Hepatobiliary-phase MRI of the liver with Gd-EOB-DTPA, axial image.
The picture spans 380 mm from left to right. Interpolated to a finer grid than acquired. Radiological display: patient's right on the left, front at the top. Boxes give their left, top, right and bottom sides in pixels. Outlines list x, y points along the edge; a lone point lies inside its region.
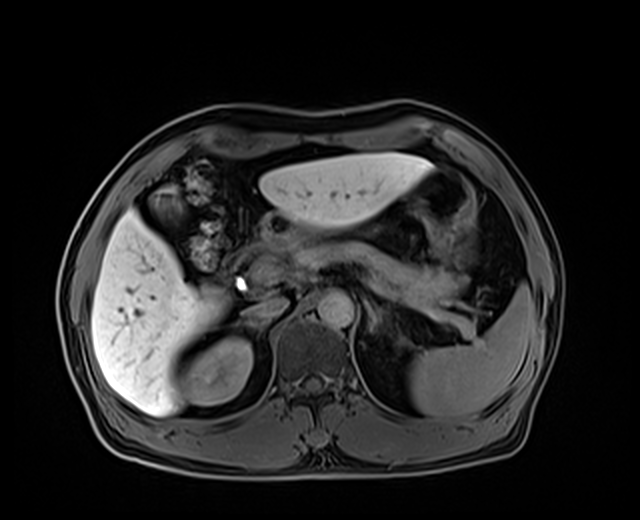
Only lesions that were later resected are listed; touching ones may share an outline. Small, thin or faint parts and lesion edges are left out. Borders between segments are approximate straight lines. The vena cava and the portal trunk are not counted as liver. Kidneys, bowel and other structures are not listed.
Findings:
- Liver: outline (128, 210) (135, 210) (139, 219) (177, 254) (184, 284) (195, 286) (206, 296) (235, 304) (219, 325) (192, 339) (173, 360) (171, 397) (177, 402) (177, 409) (171, 415) (148, 413) (120, 395) (106, 379) (92, 343) (90, 306) (94, 301) (100, 264) (116, 222) and box left=260, top=150, right=433, bottom=225
- Spleen: outline (520, 286) (527, 288) (527, 343) (511, 374) (511, 381) (485, 403) (465, 413) (453, 417) (422, 413) (412, 395) (412, 370) (416, 369) (418, 362) (438, 350) (469, 348) (470, 344) (481, 342) (512, 305)
No lesion that was later resected is cut by this slice.